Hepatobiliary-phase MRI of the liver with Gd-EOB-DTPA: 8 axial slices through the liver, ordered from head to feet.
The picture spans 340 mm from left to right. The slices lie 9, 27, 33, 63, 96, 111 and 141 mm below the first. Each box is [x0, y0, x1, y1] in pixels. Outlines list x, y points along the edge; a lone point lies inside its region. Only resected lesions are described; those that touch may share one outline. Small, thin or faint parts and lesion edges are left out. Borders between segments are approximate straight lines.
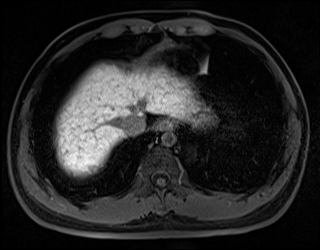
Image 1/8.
Cuts segments 2, 4, 7 and 8. Hepatic lesion at [193, 107, 211, 125], located in segment 2, longest diameter 22 mm here, darker than the surrounding parenchyma.
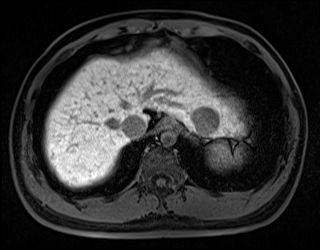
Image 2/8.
Cuts segments 1, 2, 4, 7 and 8. Hepatic lesion at [190, 106, 220, 136], located in segment 2, measuring 35 mm on this slice, darker than the surrounding parenchyma.
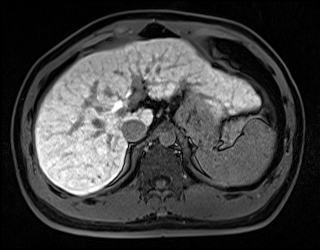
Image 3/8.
Cuts segments 1, 2, 4, 7 and 8. Hepatic lesion at [190, 112, 216, 135], in segment 2, measuring 29 mm on this slice, hypointense to the surrounding liver.
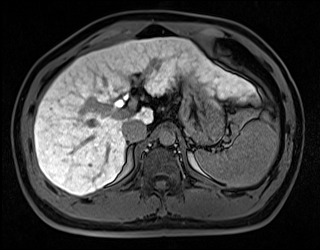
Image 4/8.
Cuts segments 1, 3, 4, 7 and 8.
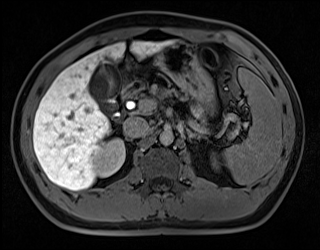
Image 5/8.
Cuts segments 3, 4, 5 and 6.
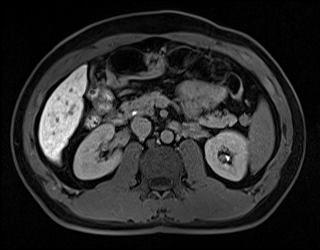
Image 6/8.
Cuts segments 5 and 6.
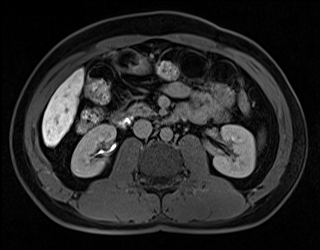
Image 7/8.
Cuts the liver.
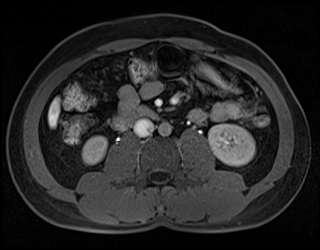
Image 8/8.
Cuts the liver.
Summary: hepatic lesion in segment 2, up to 38 mm across; later resected. Pathology after resection: hepatocellular carcinoma. Non-tumoral liver on pathology: fibrosis or cirrhosis.